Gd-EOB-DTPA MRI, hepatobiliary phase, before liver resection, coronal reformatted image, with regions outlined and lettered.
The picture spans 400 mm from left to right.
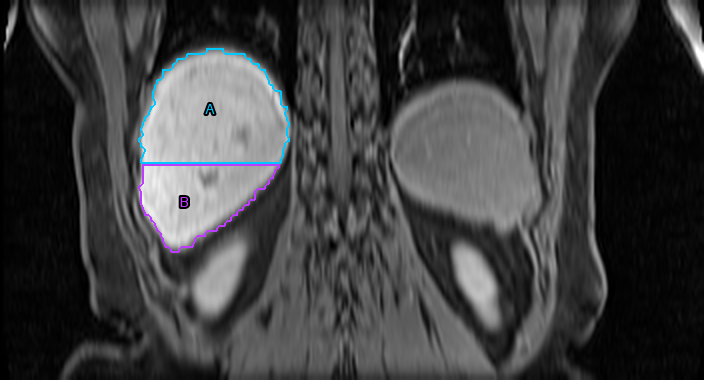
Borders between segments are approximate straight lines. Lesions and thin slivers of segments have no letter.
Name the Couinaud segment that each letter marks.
A: segment VII
B: segment VI